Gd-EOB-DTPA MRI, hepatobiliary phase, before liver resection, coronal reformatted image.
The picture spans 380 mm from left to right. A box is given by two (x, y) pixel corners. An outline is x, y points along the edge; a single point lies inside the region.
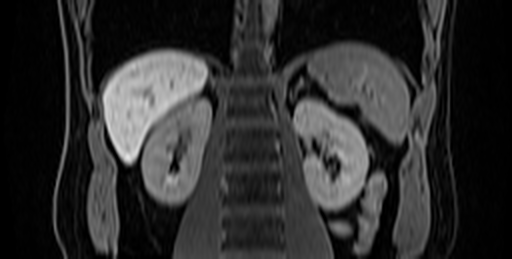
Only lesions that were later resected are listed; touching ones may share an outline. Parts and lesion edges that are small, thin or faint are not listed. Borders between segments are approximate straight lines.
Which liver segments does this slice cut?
Segments VI and VII.
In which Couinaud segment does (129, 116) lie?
Segment VI (right posterior section, inferior).